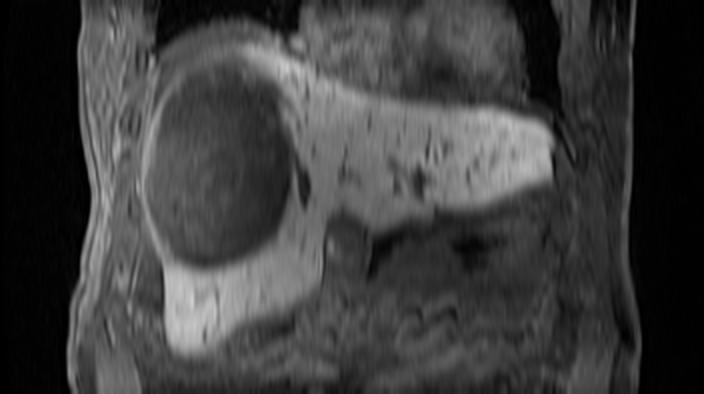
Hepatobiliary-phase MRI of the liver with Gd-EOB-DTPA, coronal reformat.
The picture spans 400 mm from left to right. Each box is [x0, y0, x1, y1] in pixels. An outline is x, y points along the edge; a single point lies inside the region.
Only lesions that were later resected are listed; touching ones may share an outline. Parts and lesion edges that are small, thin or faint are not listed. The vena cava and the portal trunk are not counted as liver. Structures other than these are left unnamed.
The liver occupies outline 211,18 254,18 309,74 346,80 369,99 540,117 555,136 551,183 523,184 492,208 401,214 386,227 333,214 312,294 245,319 219,340 222,356 177,356 164,324 166,272 144,220 140,149 170,72 160,50. Focal liver lesion: outline 215,49 244,49 243,62 279,75 285,87 279,96 297,155 297,195 289,226 272,251 241,264 234,276 183,276 162,257 146,213 154,100 170,90 173,74 206,68, longest diameter 134 mm here, hypointense to the surrounding liver.